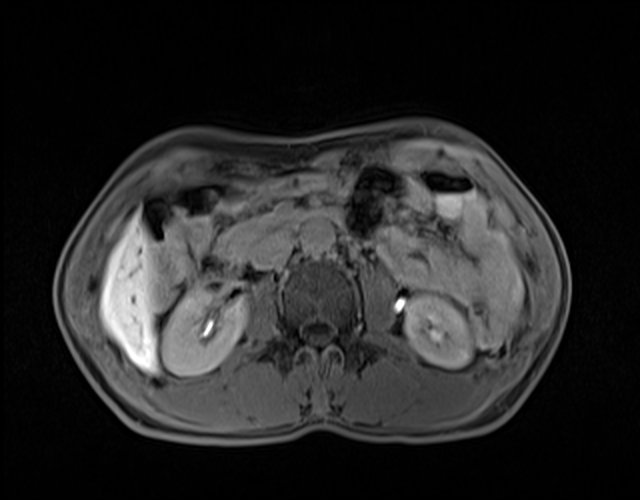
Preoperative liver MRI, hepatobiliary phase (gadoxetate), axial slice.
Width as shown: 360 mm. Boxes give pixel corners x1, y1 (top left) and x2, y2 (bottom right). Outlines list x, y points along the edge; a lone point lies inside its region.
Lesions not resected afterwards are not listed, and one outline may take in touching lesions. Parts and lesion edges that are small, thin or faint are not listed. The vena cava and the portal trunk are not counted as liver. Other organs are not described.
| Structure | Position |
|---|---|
| liver | x1=100 y1=210 x2=161 y2=379 |
| right back muscle group (paraspinal) | x1=162 y1=364 x2=313 y2=427 |
| left back muscle group (paraspinal) | x1=330 y1=360 x2=477 y2=425 |